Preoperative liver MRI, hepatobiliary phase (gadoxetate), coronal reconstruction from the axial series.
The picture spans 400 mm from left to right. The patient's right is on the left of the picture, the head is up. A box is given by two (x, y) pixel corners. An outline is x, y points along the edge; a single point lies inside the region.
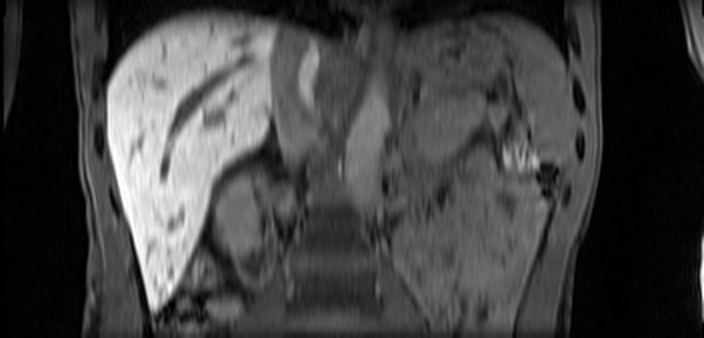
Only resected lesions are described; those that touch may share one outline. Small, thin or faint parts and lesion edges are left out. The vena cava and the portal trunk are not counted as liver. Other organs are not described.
Liver: outline (190, 11) (229, 11) (231, 16) (242, 16) (245, 21) (250, 21) (252, 26) (275, 27) (275, 120) (256, 147) (247, 147) (239, 157) (231, 157) (221, 170) (211, 186) (207, 215) (197, 233) (181, 283) (160, 311) (151, 311) (106, 141) (106, 96) (116, 64) (134, 43) (146, 37) (155, 26) (163, 26) (171, 16) (188, 16) and point (338, 80). The spleen lies at outline (517, 32) (530, 32) (533, 37) (540, 37) (557, 54) (565, 101) (563, 141) (569, 143) (567, 157) (562, 163) (558, 157) (548, 157) (534, 141) (538, 128) (522, 88) (522, 70) (518, 67) (520, 48) (514, 40). The hepatic lesion occupies outline (335, 53) (339, 58) (350, 58) (359, 64) (363, 88) (360, 94) (353, 96) (350, 105) (335, 105) (334, 115) (319, 115) (310, 93) (316, 88) (314, 64) (324, 63), longest diameter 37 mm here, darker than the surrounding parenchyma.